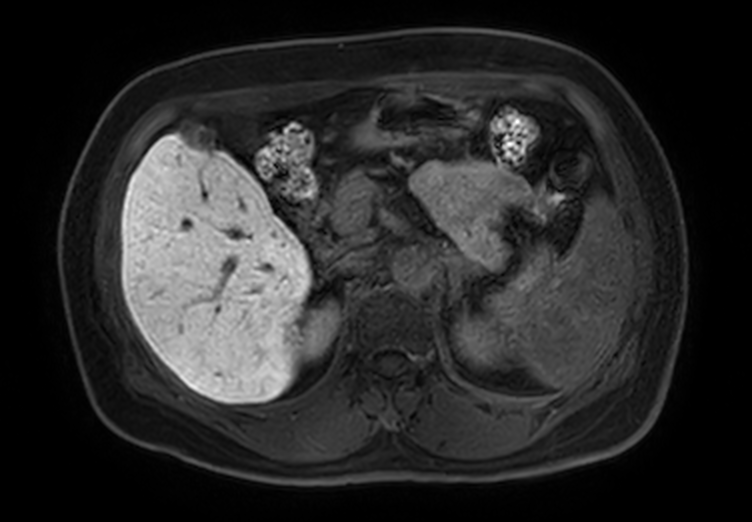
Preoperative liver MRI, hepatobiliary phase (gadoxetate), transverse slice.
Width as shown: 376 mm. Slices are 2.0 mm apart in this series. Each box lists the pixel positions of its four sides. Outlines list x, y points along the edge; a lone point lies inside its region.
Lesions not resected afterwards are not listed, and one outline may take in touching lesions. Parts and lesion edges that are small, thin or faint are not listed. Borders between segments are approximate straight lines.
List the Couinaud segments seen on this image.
Segments V and VI.
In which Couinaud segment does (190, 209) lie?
Segment V.
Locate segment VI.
left=122, top=272, right=309, bottom=403.
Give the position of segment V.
left=122, top=120, right=307, bottom=275.
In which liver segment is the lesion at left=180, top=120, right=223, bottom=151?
Segment V.
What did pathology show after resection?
Hepatocellular carcinoma.